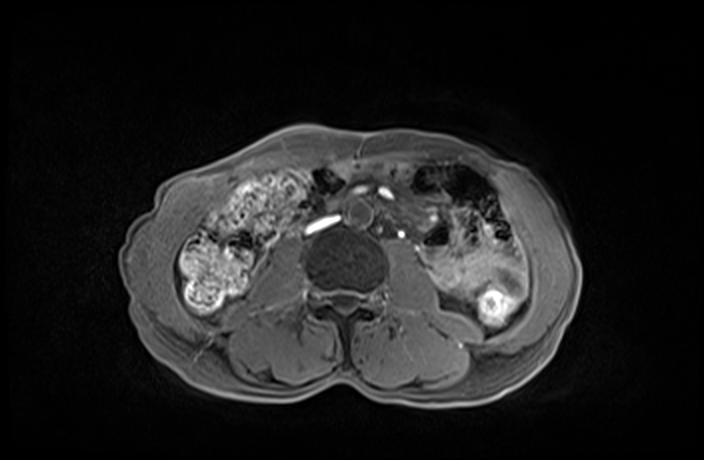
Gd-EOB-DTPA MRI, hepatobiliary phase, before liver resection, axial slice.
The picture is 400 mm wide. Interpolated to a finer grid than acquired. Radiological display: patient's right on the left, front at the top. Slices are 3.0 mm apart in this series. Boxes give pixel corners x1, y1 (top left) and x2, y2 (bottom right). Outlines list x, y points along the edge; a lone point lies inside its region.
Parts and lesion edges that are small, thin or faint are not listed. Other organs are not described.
Right paraspinal muscle group (erector spinae): outline 304,322 323,328 331,340 325,371 294,381 276,375 271,365 265,371 252,371 232,359 232,340 240,328 279,328 291,332 299,342. The left paraspinal muscle group (erector spinae) occupies outline 372,324 385,324 390,338 406,332 437,334 459,346 463,363 457,371 443,377 412,375 389,383 376,381 362,371 361,365 356,365 354,347 356,338.